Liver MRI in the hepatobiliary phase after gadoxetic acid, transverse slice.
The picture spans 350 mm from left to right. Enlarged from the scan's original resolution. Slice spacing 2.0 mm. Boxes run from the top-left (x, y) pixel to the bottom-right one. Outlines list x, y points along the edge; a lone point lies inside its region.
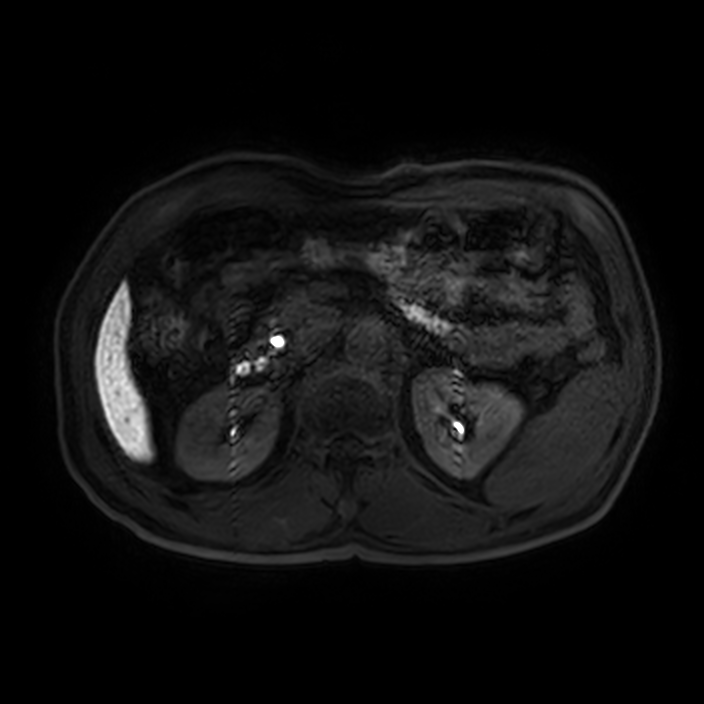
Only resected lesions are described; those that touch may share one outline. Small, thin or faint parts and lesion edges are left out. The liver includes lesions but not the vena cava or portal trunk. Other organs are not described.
Liver: outline 120,288 125,288 127,292 127,321 123,332 125,371 143,408 151,450 147,459 130,455 120,445 108,423 96,375 96,350 102,324. Spleen: outline 594,370 605,372 613,380 613,407 599,451 567,485 556,487 543,497 530,499 529,503 500,503 494,499 488,493 488,480 496,468 512,457 526,430 549,416 558,400. The right back muscle group (paraspinal) is seen at (200, 470) to (339, 541). The left back muscle group (paraspinal) lies at (356, 468) to (493, 545).